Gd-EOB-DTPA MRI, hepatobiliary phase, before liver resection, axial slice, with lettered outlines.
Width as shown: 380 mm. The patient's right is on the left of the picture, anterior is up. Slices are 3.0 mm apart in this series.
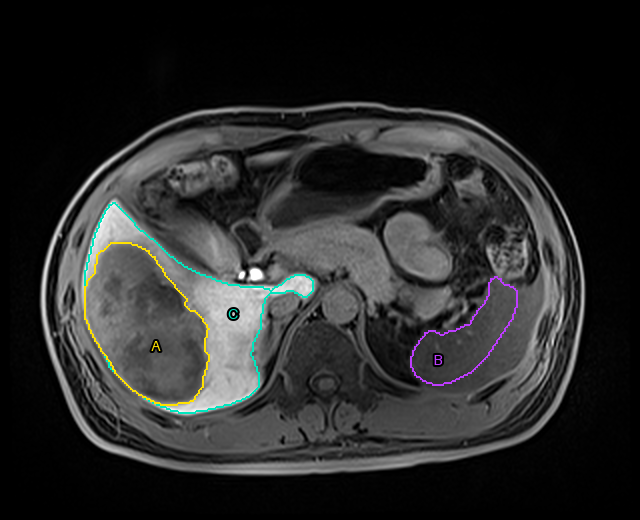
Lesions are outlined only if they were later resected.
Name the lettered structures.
A: liver lesion (later resected)
B: spleen
C: liver